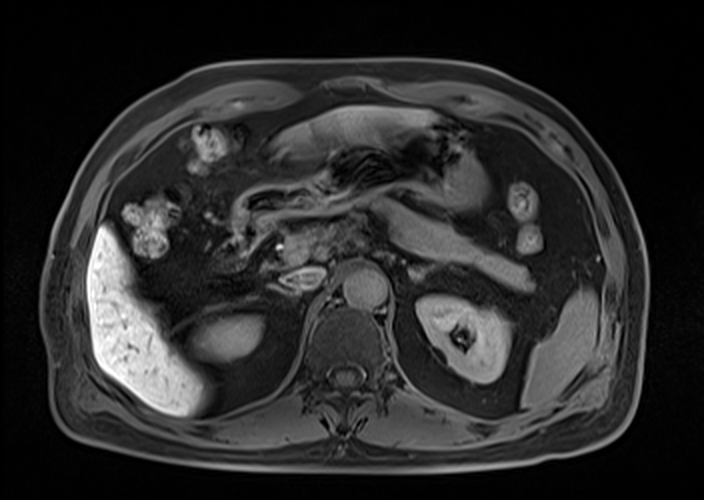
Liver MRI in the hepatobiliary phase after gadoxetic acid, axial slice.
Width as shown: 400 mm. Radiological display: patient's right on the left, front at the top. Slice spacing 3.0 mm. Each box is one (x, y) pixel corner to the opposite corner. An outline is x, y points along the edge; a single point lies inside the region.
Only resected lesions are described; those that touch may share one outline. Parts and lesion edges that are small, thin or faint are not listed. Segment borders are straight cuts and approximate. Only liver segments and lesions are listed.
Segment III: outline 362,104 423,108 441,116 441,121 419,131 403,133 342,135 334,131 303,145 288,145 283,149 278,147 278,140 284,130 342,106. Segment V occupies (86, 224) to (151, 319). Segment VI lies at (88, 316) to (205, 415).